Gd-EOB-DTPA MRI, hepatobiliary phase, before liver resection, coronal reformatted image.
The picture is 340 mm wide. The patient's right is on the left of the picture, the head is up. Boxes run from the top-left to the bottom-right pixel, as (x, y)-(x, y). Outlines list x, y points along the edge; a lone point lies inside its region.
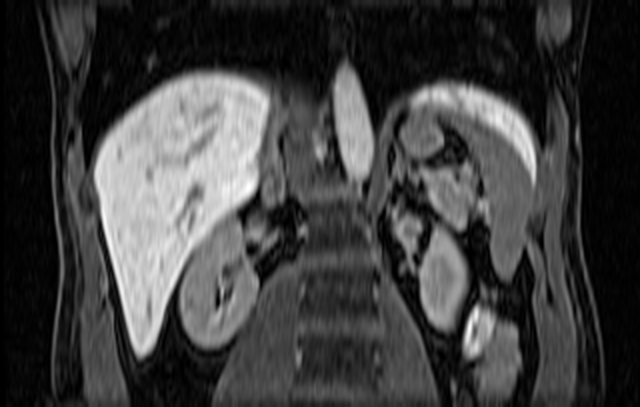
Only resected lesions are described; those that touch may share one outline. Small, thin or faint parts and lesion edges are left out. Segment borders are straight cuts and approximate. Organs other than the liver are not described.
{"segment II (left lateral section, superior)": "outline (437, 85) (474, 85) (476, 90) (490, 90) (493, 96) (500, 96) (509, 107) (514, 107) (519, 117) (485, 118) (482, 112) (471, 112) (468, 106) (453, 106) (450, 101) (414, 100) (423, 90) (435, 90)", "segment III (left lateral section, inferior)": "outline (519, 118) (525, 120) (525, 128) (533, 154) (532, 157) (523, 157) (520, 148) (514, 145) (512, 137) (508, 134) (508, 131) (506, 129) (501, 129) (498, 123) (492, 122) (492, 119)", "segment V (right anterior section, inferior)": "outline (97, 164) (143, 164) (143, 168) (135, 169) (126, 180) (119, 180) (116, 186) (100, 186) (99, 191) (96, 185)", "segment VI (right posterior section, inferior)": "outline (144, 164) (256, 164) (257, 173) (249, 196) (217, 219) (207, 235) (195, 242) (185, 255) (165, 301) (157, 337) (151, 349) (139, 355) (128, 332) (104, 230) (100, 187) (116, 187) (135, 170) (142, 170)", "segment VII (right posterior section, superior)": "outline (185, 73) (234, 73) (263, 91) (267, 111) (255, 163) (160, 163) (161, 158) (182, 151) (174, 139) (182, 131) (160, 118) (143, 118) (132, 108) (169, 79) (182, 79)", "segment VIII (right anterior section, superior)": "outline (130, 108) (143, 119) (160, 119) (173, 130) (180, 130) (181, 134) (173, 139) (181, 151) (161, 157) (159, 163) (98, 163) (108, 131)"}
No lesion that was later resected is cut by this slice.